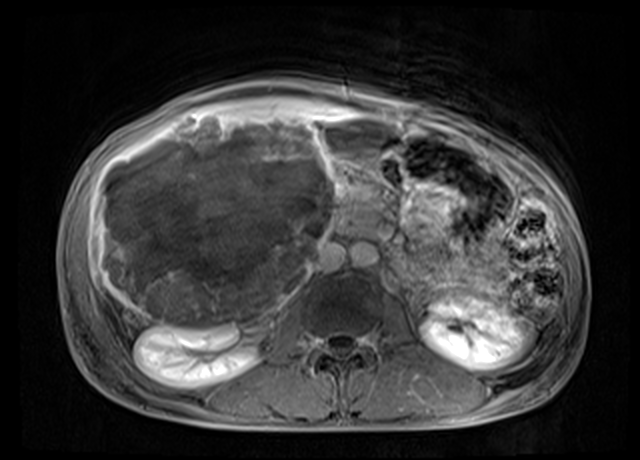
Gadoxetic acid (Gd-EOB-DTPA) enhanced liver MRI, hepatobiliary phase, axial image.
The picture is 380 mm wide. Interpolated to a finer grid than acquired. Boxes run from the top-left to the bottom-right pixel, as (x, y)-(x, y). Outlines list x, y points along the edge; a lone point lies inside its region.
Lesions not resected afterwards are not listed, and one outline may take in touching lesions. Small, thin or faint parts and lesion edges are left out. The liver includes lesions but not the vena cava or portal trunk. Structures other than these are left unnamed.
Liver: (88, 96)-(399, 329). Right paraspinal musculature: (208, 368)-(331, 421). The left paraspinal musculature is seen at (350, 366)-(483, 421). The liver lesion occupies (98, 112)-(339, 329), 152 mm across on this slice, hypointense to the surrounding liver.